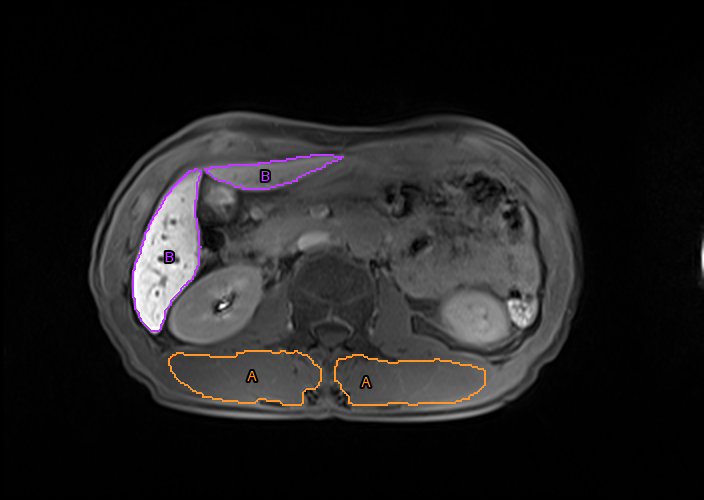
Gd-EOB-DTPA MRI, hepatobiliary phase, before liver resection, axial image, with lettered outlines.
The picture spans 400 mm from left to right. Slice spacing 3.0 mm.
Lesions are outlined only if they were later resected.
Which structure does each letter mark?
A: paraspinal musculature
B: liver